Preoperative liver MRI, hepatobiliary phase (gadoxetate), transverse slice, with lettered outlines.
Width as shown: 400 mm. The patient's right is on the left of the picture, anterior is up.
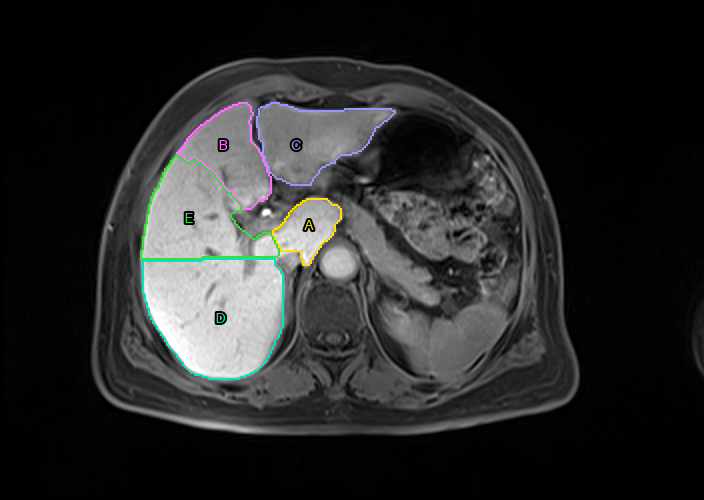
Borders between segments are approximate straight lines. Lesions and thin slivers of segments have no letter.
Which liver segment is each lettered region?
A: segment I
B: segment IV
C: segment III
D: segment VI
E: segment V